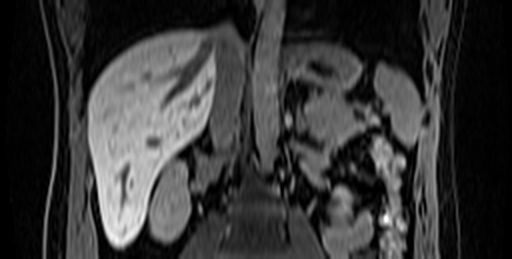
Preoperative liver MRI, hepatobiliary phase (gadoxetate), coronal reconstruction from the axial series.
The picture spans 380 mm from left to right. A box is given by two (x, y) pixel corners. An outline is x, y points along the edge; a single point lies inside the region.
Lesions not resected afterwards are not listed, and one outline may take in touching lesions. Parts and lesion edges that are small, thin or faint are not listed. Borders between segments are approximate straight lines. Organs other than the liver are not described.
Segment VI: outline (90, 101) (211, 101) (205, 124) (199, 132) (190, 137) (184, 145) (180, 145) (157, 171) (149, 191) (143, 221) (135, 237) (124, 246) (115, 246) (110, 241) (100, 213) (98, 183) (88, 140). Segment VII lies at outline (159, 32) (201, 33) (201, 51) (213, 53) (215, 61) (211, 100) (90, 100) (96, 82) (116, 57) (120, 57) (126, 49) (132, 49) (139, 40) (147, 40) (149, 36) (157, 36).
No resected lesion lies on this slice.